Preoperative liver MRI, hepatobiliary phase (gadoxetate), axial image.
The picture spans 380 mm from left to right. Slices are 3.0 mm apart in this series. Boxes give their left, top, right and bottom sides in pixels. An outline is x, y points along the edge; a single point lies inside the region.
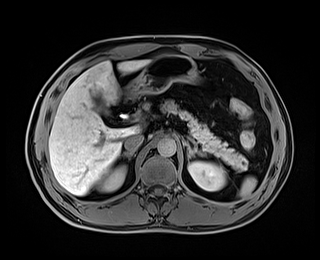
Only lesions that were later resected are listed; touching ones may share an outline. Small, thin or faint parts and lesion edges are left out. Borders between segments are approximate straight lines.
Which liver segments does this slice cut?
Segments III, IV, V and VI.
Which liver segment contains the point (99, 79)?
Segment IV.
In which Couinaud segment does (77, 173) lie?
Segment VI.
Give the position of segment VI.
Outline (119, 146) (120, 146) (120, 149) (118, 154) (83, 194) (79, 195) (69, 191) (58, 181) (54, 174) (50, 159).
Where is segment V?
Outline (72, 84) (90, 96) (92, 108) (100, 117) (105, 126) (111, 129) (127, 129) (128, 134) (122, 140) (120, 145) (50, 158) (49, 140) (54, 119) (64, 94).
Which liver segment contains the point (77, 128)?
Segment V.